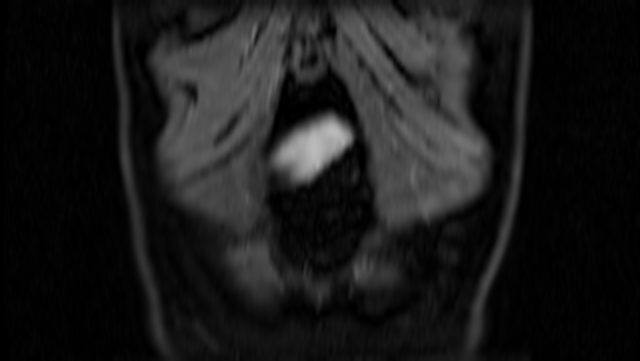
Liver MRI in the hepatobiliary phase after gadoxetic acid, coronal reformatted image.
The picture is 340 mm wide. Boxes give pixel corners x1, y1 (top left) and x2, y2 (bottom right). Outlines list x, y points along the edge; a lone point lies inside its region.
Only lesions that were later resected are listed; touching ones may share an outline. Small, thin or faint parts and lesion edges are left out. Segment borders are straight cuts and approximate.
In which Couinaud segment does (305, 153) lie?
Segment III.
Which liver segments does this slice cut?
Segment III.